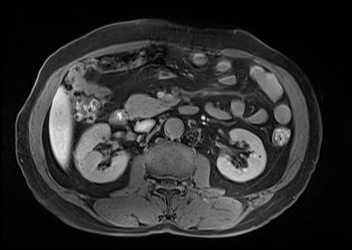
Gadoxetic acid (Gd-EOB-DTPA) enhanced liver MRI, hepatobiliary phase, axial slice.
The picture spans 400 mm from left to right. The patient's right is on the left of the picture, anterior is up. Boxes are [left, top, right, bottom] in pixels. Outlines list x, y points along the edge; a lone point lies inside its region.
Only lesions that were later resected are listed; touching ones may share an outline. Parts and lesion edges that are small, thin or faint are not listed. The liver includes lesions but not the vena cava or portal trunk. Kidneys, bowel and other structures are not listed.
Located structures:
- Liver: [49, 86, 70, 166]
- Right paraspinal muscle group (erector spinae): [96, 197, 164, 226]
- Left paraspinal muscle group (erector spinae): [172, 197, 241, 228]